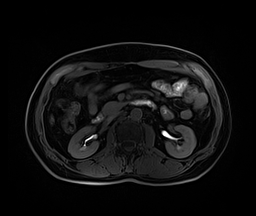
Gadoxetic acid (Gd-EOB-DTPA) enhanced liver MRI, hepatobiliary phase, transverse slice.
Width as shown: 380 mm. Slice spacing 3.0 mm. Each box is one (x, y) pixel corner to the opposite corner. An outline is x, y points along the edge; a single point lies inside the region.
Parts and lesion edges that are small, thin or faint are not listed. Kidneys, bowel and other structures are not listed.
Located structures:
- Right paraspinal musculature: (77, 155) to (125, 175)
- Left paraspinal musculature: (135, 155) to (182, 175)